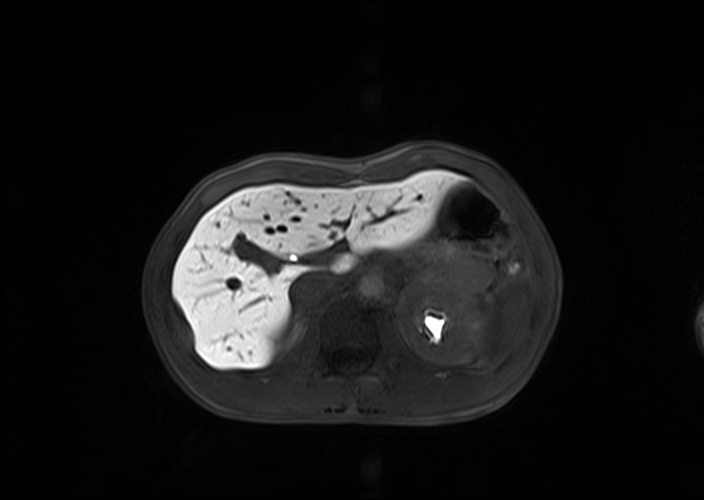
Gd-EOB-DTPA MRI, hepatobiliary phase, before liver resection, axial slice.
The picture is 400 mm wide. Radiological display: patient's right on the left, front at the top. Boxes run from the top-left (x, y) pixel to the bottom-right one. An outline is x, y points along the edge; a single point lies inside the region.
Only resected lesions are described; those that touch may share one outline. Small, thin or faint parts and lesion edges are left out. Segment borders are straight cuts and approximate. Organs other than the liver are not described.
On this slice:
- Segment I: (330, 252) to (357, 273)
- Segment III: (346, 168) to (469, 255)
- Segment IV: outline 270,184 359,188 359,199 349,214 349,221 345,222 341,237 319,258 317,267 252,191 256,186
- Segment V: outline 246,188 259,198 315,266 313,271 302,273 289,291 176,267 182,246 200,218 220,200
- Segment VI: outline 176,268 287,292 291,306 289,321 283,335 275,342 271,361 265,367 214,367 196,351 188,318 172,299 172,272
No lesion that was later resected is cut by this slice.